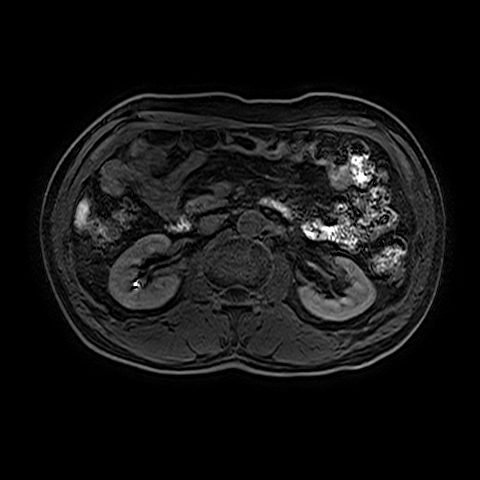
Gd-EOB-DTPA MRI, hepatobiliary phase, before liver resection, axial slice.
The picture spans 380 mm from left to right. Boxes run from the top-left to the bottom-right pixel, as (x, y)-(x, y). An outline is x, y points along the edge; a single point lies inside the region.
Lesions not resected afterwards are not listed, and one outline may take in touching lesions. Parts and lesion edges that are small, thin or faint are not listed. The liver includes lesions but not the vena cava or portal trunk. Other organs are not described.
The liver is seen at outline (82, 202) (86, 203) (87, 209) (85, 213) (84, 221) (81, 224) (78, 224) (76, 222) (77, 211) (79, 205). The right paraspinal musculature is seen at outline (187, 310) (207, 310) (213, 315) (230, 316) (233, 328) (226, 335) (222, 334) (218, 337) (219, 350) (199, 352) (191, 356) (164, 355) (139, 348) (127, 337) (128, 330) (134, 327) (151, 326). Left paraspinal musculature: outline (266, 309) (275, 309) (317, 336) (339, 342) (341, 351) (329, 359) (312, 362) (278, 360) (268, 354) (252, 353) (248, 347) (251, 337) (242, 336) (240, 325) (243, 318) (253, 319).